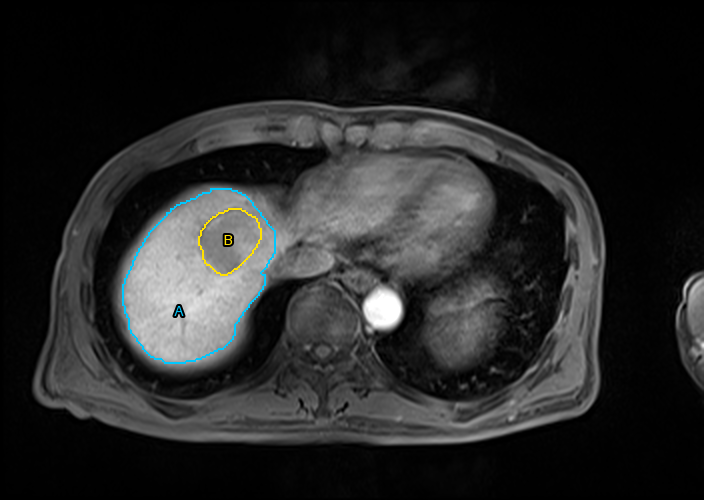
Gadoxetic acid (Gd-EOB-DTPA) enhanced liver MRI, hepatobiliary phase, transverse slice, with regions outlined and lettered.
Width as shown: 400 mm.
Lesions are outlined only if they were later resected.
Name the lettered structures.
A: liver
B: hepatic lesion (later resected)